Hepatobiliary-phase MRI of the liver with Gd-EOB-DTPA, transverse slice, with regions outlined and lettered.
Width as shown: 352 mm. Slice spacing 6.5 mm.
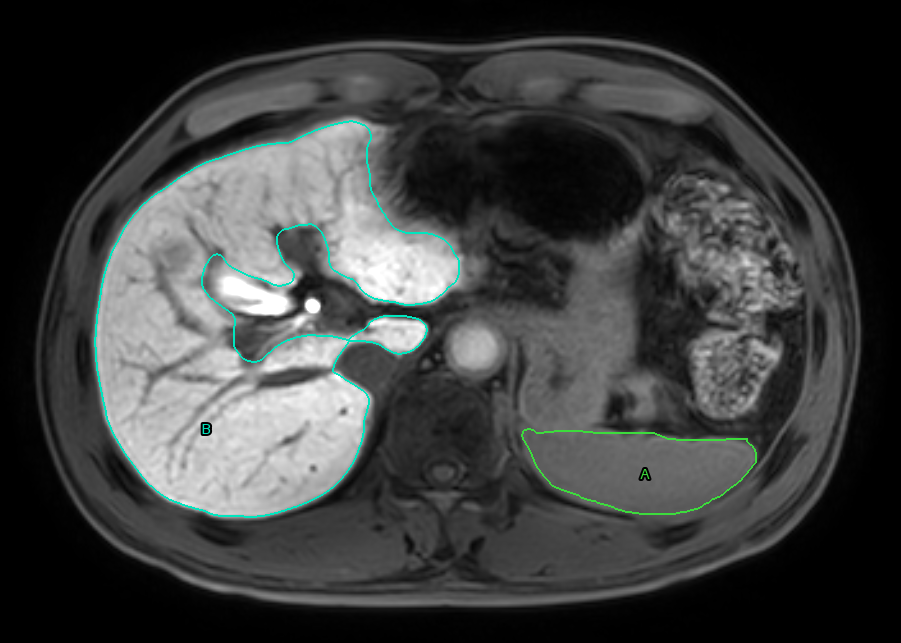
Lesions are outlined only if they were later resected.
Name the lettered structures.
A: spleen
B: liver